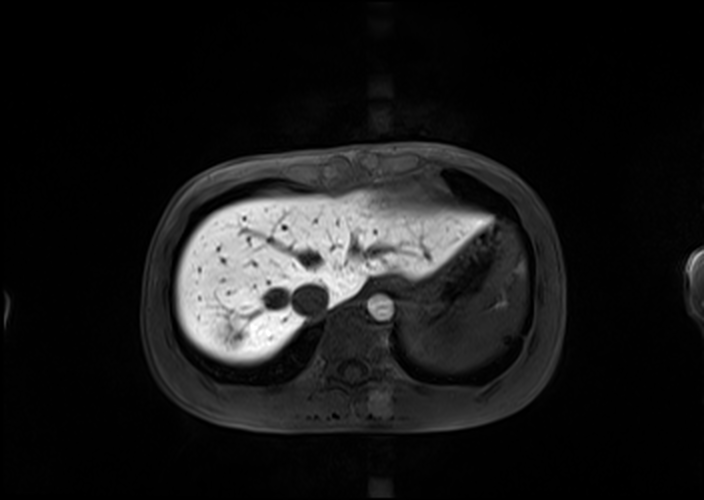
Liver MRI in the hepatobiliary phase after gadoxetic acid, transverse slice.
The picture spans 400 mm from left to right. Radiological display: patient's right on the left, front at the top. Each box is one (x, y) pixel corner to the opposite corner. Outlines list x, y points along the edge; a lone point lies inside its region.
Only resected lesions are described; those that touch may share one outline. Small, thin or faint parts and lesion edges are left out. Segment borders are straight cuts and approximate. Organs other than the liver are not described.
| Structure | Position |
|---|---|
| segment 1 | outline 334,270 357,270 367,276 367,281 357,292 357,295 345,301 338,301 330,309 328,307 326,286 322,283 322,278 |
| segment 2 | outline 356,194 371,194 396,204 469,208 491,214 493,219 470,237 451,259 423,279 402,277 399,273 376,273 368,277 357,269 346,269 350,253 352,196 |
| segment 4 | outline 276,196 351,196 349,253 345,269 334,269 320,277 |
| segment 7 | outline 176,296 291,300 295,311 305,316 305,321 275,351 255,359 230,359 206,351 184,331 |
| segment 8 | outline 274,196 313,262 321,285 302,285 291,299 178,295 176,280 180,258 196,228 216,210 232,202 |
| liver lesion | outline 230,324 232,330 241,330 243,332 243,339 240,339 239,343 234,343 233,345 226,343 226,340 224,339 224,330 226,329 226,326 229,326; in segment 7; measuring 12 mm on this slice; darker than the surrounding parenchyma |